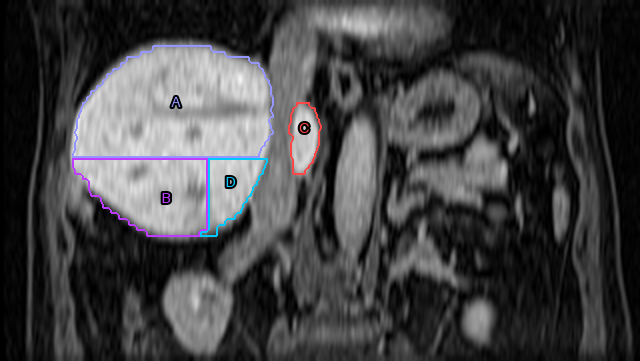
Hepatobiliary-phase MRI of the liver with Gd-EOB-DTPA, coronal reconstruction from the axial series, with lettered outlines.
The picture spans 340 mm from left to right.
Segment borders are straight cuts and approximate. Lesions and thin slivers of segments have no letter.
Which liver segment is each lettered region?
A: segment VII
B: segment V
C: segment I
D: segment VI